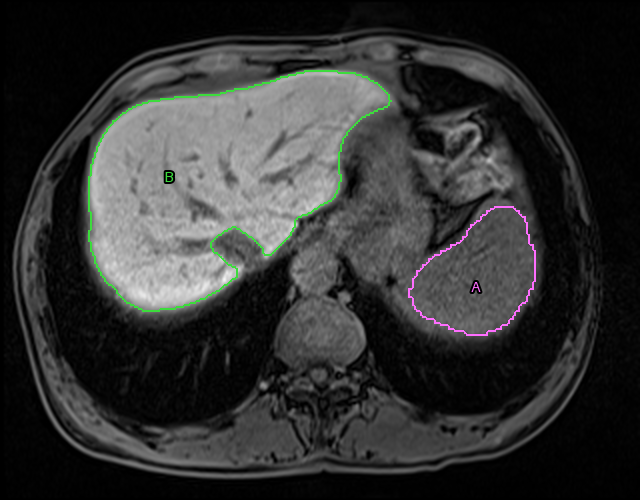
Gd-EOB-DTPA MRI, hepatobiliary phase, before liver resection, axial slice, with lettered outlines.
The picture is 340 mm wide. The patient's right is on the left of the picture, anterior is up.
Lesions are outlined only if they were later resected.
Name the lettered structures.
A: spleen
B: liver